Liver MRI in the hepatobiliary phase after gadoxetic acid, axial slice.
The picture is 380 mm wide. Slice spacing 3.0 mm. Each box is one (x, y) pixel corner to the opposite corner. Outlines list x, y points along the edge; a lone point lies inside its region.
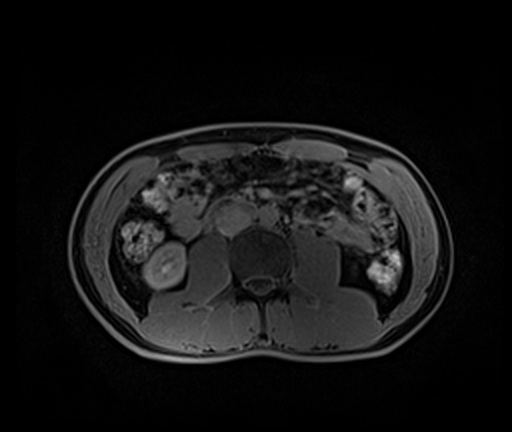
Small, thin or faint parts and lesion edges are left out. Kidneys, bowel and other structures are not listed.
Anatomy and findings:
- Right paraspinal muscle group: outline 232,296 235,298 234,308 255,308 259,324 247,343 237,351 174,351 148,339 140,329 140,320 150,314 209,312 212,308 225,304
- Left paraspinal muscle group: outline 292,296 305,296 312,306 361,310 381,324 381,331 357,347 334,343 292,349 276,343 266,329 268,312 276,304 289,306